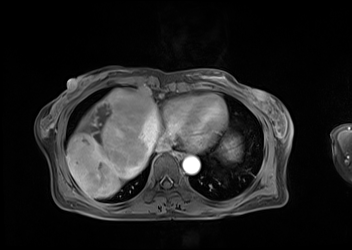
Preoperative liver MRI, hepatobiliary phase (gadoxetate): 7 axial images, cranial to caudal.
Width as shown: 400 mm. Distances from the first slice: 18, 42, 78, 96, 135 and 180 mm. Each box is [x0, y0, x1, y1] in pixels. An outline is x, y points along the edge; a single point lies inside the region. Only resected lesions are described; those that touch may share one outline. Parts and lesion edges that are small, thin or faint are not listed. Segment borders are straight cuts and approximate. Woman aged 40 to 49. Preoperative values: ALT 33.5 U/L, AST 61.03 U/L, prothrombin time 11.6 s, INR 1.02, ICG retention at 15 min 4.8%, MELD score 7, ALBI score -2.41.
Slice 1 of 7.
Cuts segments VII and VIII. Lesion at [68, 89, 157, 196], in segments VII and VIII, 131 mm across on this slice, hypointense to the surrounding liver.
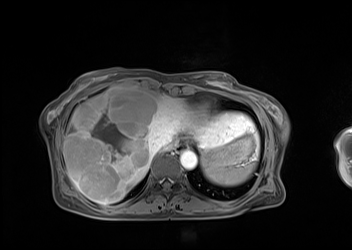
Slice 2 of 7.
Cuts segments II, IV, VII and VIII. Lesion at [65, 89, 158, 201], in segments VII and VIII, 136 mm across on this slice.
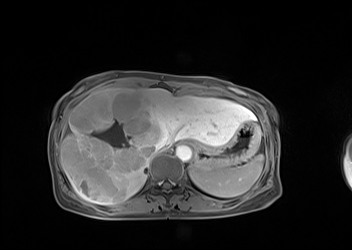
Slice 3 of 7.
Cuts segments II, IV, VII and VIII. Lesion at [61, 86, 162, 203], lying in segments VII and VIII, longest diameter 140 mm here.
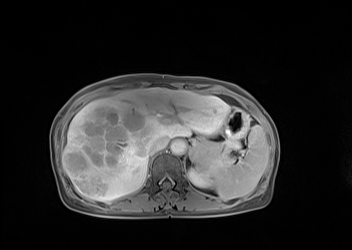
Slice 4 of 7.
Cuts segments I, III, IV, VII and VIII. Lesion at [62, 100, 157, 200], in segments VII and VIII, 119 mm across on this slice.
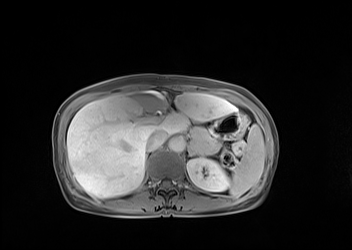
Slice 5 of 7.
Cuts segments I, III, VII and VIII.
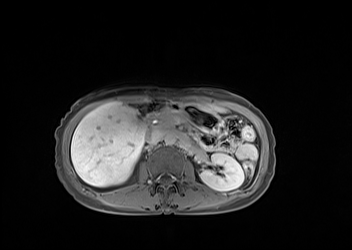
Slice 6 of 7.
Cuts segments III, V and VI.
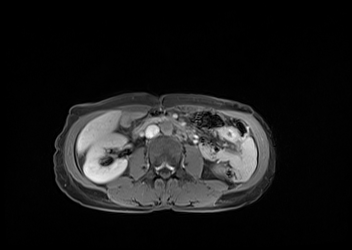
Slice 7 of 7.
Cuts the liver.
Overall: lesion in segments VII and VIII, up to 141 mm across; later resected. Pathology after resection: hepatocellular carcinoma. Non-tumoral liver on pathology: fibrosis or cirrhosis.
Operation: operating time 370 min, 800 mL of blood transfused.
No post-hepatectomy liver failure of grade B or C was recorded.